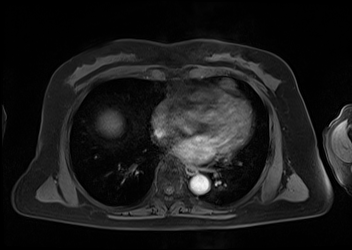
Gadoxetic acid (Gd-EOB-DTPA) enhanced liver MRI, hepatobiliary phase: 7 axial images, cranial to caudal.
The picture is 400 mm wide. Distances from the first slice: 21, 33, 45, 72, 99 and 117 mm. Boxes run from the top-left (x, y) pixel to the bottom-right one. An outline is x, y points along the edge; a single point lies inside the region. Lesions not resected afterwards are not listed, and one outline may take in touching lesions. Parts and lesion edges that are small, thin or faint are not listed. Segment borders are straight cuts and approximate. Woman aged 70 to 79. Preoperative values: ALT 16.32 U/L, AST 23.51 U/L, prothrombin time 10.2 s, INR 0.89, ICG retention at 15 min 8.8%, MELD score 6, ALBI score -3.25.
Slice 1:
Cuts segment VIII.
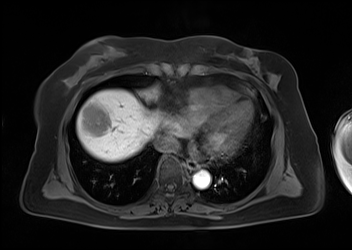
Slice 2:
Cuts segments IV and VIII. Hepatic lesion at (81, 100) to (111, 137), in segment VIII, measuring 43 mm on this slice, hypointense relative to the liver.
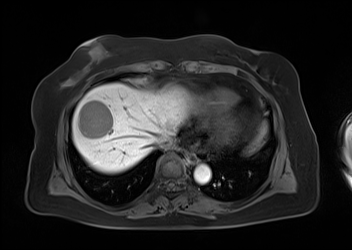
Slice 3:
Cuts segments II, IV, VII and VIII. Hepatic lesion at (78, 100) to (112, 138), lying in segment VIII, measuring 46 mm on this slice, hypointense relative to the liver.
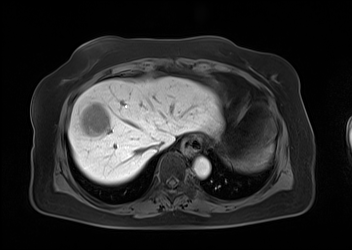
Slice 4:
Cuts segments I, II, IV, VII and VIII. Hepatic lesion at (80, 102) to (110, 136), located in segment VIII, 40 mm across on this slice, darker than the surrounding parenchyma.
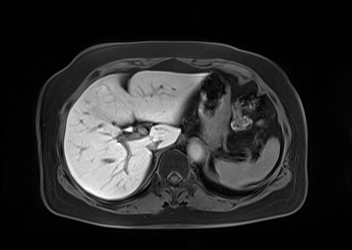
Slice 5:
Cuts segments I, III, IV, V and VI.
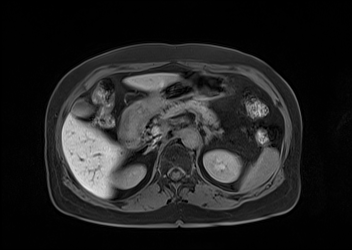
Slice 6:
Cuts segments III, V and VI.
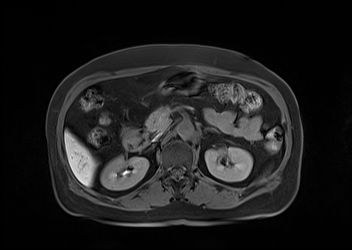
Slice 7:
Cuts the liver.
Overall: hepatic lesion in segment VIII, up to 46 mm across; later resected. Histology of the resected specimen: hepatocellular carcinoma.
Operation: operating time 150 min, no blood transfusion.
Outcome: no grade B/C post-hepatectomy liver failure.